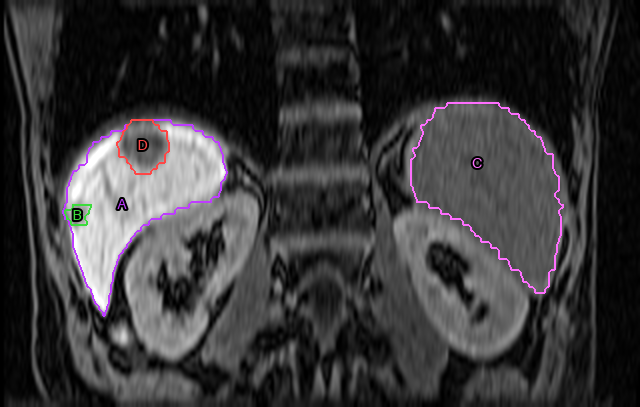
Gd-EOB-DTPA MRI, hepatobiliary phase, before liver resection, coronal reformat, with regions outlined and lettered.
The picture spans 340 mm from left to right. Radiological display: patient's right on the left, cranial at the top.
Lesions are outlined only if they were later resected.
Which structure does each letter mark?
A: liver
B: liver lesion (later resected)
C: spleen
D: liver lesion (later resected)